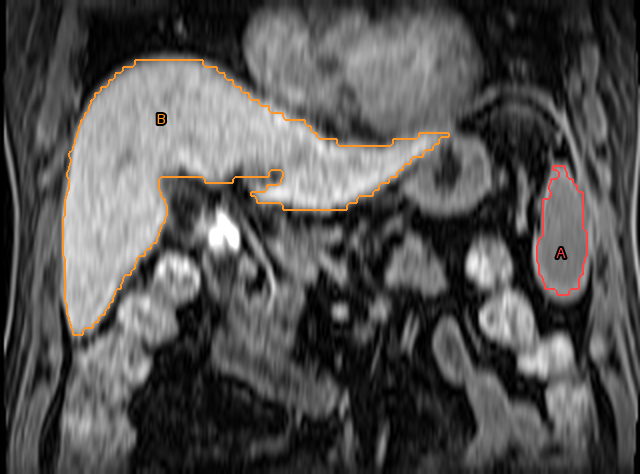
Gadoxetic acid (Gd-EOB-DTPA) enhanced liver MRI, hepatobiliary phase, coronal reformatted image, with lettered outlines.
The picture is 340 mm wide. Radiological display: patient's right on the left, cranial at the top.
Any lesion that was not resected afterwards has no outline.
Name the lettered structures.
A: spleen
B: liver